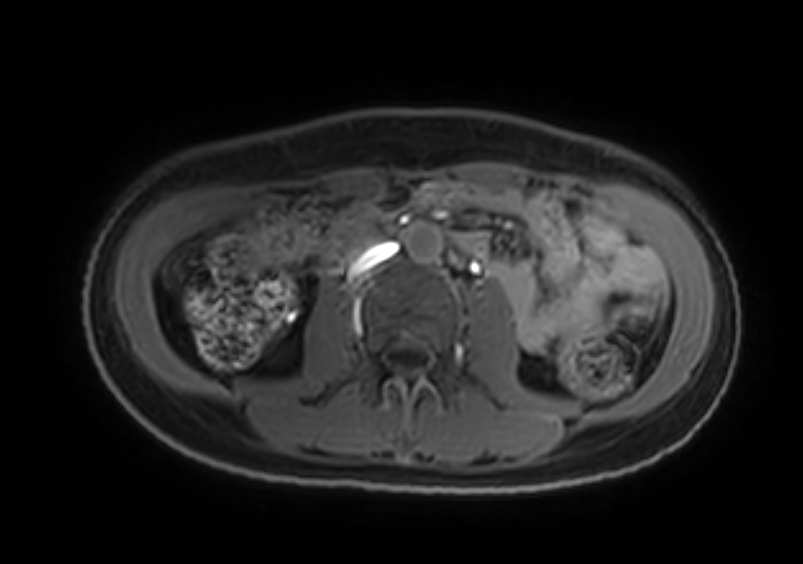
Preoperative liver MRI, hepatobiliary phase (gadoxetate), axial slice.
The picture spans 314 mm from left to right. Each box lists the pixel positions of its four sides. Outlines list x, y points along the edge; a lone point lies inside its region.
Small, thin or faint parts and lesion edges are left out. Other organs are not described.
On this slice:
- Right back muscle group (paraspinal): outline (352, 381) (358, 381) (373, 405) (381, 405) (390, 390) (397, 394) (404, 417) (401, 459) (388, 451) (365, 457) (304, 445) (301, 452) (287, 451) (263, 441) (248, 421) (248, 404) (260, 394) (289, 395) (314, 407)
- Left back muscle group (paraspinal): outline (458, 383) (475, 386) (503, 408) (539, 409) (558, 415) (564, 424) (562, 442) (533, 460) (492, 456) (465, 467) (432, 461) (415, 445) (419, 404) (433, 400) (446, 405) (457, 392)